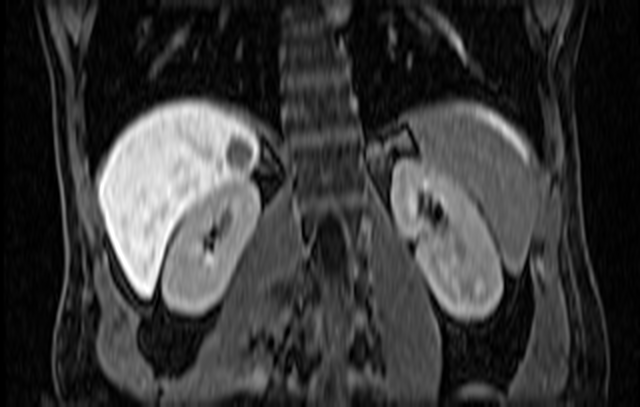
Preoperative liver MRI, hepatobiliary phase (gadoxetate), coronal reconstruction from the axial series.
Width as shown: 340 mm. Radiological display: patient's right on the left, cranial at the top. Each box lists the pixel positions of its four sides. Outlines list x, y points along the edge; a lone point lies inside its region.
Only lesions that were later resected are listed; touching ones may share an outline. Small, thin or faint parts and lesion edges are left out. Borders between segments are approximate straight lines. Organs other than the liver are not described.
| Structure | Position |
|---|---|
| S6 | outline (107, 164) (251, 164) (251, 168) (246, 180) (237, 180) (234, 186) (218, 186) (216, 191) (209, 191) (206, 197) (183, 210) (171, 227) (151, 292) (139, 293) (116, 252) (100, 202) (100, 182) |
| S7 | outline (167, 102) (210, 102) (223, 113) (238, 113) (257, 142) (253, 162) (110, 163) (112, 148) (124, 131) (145, 113) (152, 113) (155, 107) (164, 107) |
| focal liver lesion | outline (231, 130) (236, 130) (239, 136) (246, 136) (253, 148) (251, 168) (246, 180) (231, 180) (224, 162) (226, 142); located in S7 with extension into S6; measuring 28 mm on this slice; hypointense to the surrounding liver |